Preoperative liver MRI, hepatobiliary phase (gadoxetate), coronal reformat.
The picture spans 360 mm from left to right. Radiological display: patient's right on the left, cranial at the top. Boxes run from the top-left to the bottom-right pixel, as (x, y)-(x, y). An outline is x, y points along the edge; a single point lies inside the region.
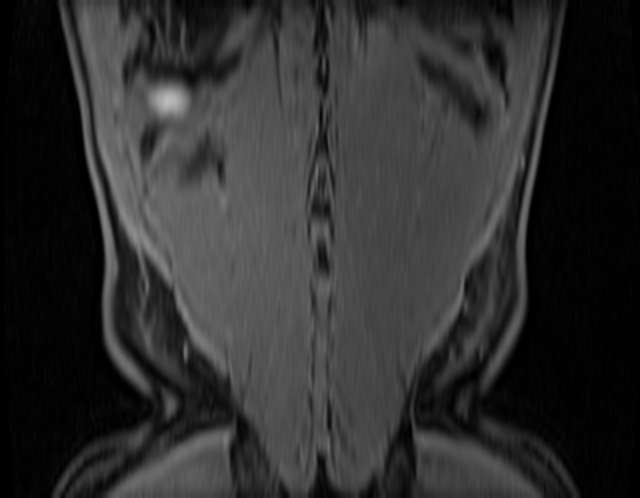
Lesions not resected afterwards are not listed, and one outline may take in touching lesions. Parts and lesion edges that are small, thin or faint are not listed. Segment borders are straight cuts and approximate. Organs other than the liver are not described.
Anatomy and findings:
- Segment VII (right posterior section, superior): (164, 96)
No lesion that was later resected is cut by this slice.